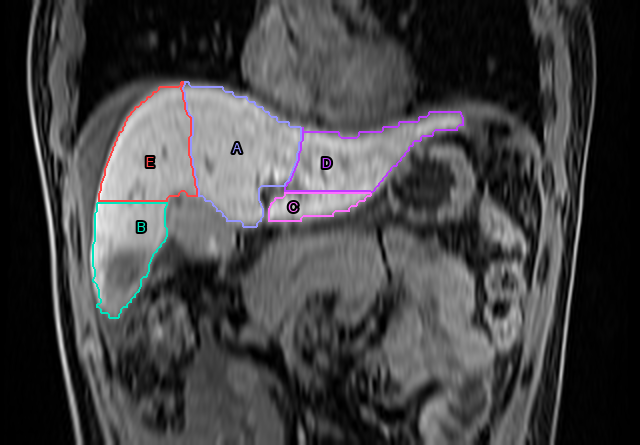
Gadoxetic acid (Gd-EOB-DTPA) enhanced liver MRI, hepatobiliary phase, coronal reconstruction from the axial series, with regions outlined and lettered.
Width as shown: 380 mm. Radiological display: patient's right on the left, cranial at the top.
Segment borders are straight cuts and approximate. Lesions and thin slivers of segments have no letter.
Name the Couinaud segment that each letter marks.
A: segment 4
B: segment 5
C: segment 3
D: segment 2
E: segment 8